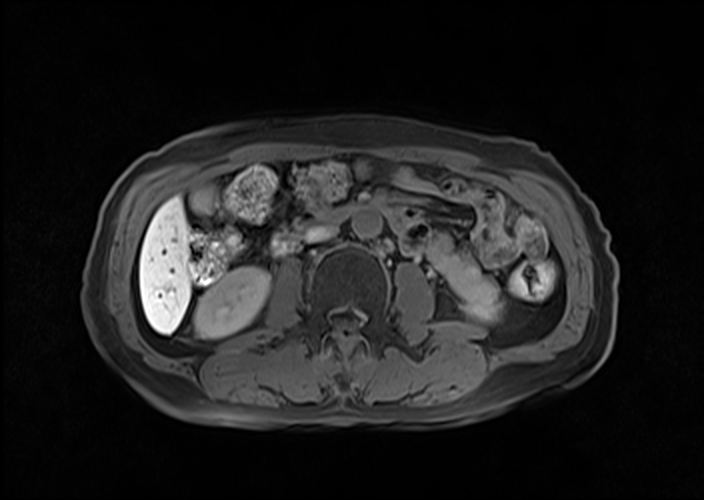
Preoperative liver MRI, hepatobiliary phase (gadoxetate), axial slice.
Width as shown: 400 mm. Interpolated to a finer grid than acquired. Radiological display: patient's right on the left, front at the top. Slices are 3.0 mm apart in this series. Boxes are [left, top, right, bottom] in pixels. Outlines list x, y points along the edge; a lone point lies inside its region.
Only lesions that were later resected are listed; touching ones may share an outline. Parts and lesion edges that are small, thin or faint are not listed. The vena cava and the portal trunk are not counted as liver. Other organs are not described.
{"liver": "[140, 194, 191, 333]", "right paraspinal musculature": "[198, 346, 329, 407]", "left paraspinal musculature": "[352, 348, 479, 407]"}